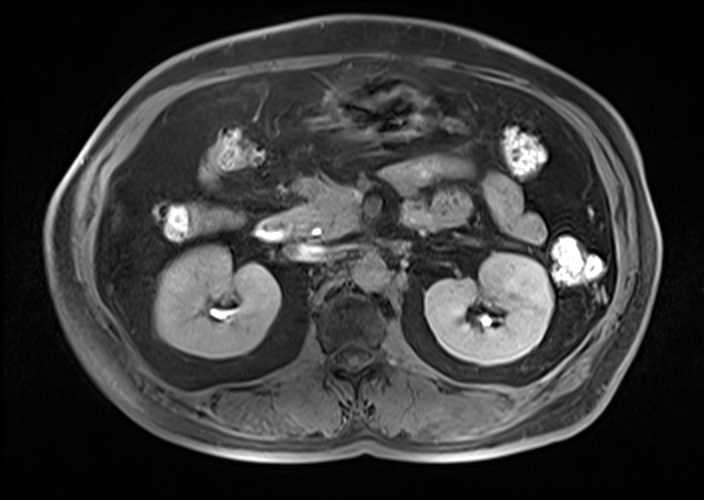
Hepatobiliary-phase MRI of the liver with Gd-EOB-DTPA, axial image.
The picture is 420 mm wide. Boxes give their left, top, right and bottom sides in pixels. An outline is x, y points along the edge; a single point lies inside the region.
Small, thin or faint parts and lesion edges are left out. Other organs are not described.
The right paraspinal muscle group is seen at left=216, top=380, right=353, bottom=437. Left paraspinal muscle group: left=362, top=374, right=507, bottom=439.